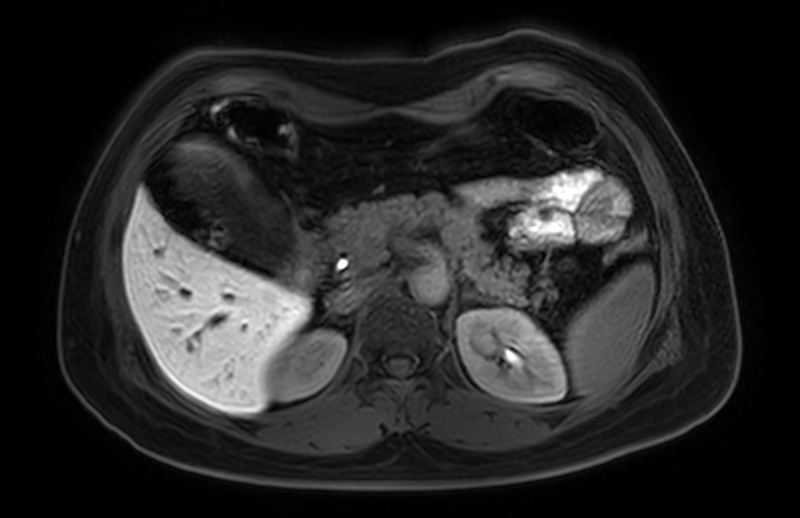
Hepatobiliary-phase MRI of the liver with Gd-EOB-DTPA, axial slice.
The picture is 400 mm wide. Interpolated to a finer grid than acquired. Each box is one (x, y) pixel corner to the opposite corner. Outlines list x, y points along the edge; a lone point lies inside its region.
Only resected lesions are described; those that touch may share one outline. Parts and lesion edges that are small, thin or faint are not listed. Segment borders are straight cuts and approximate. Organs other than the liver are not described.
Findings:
- Segment V: outline 138,190 143,190 161,219 192,246 303,299 128,299 122,246
- Segment VI: outline 190,298 303,300 307,304 305,319 267,362 265,403 261,409 247,413 218,409 184,391 158,365 130,300
No lesion that was later resected is cut by this slice.